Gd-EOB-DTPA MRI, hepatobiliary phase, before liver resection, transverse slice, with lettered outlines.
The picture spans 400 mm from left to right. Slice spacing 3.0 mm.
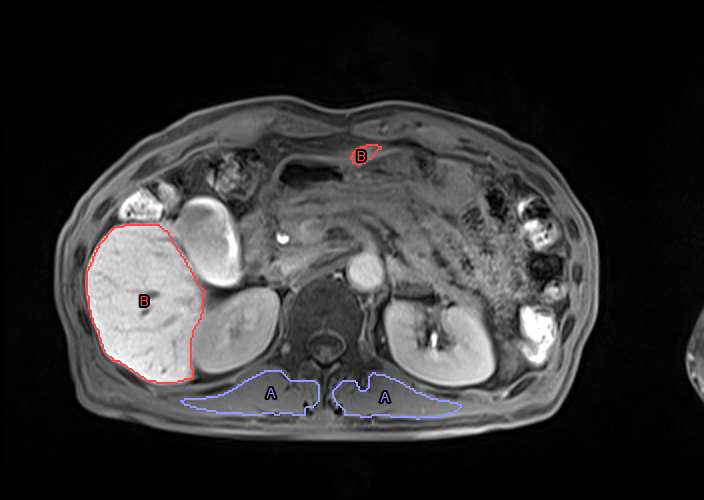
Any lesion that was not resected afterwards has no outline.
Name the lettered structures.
A: back muscle group (paraspinal)
B: liver